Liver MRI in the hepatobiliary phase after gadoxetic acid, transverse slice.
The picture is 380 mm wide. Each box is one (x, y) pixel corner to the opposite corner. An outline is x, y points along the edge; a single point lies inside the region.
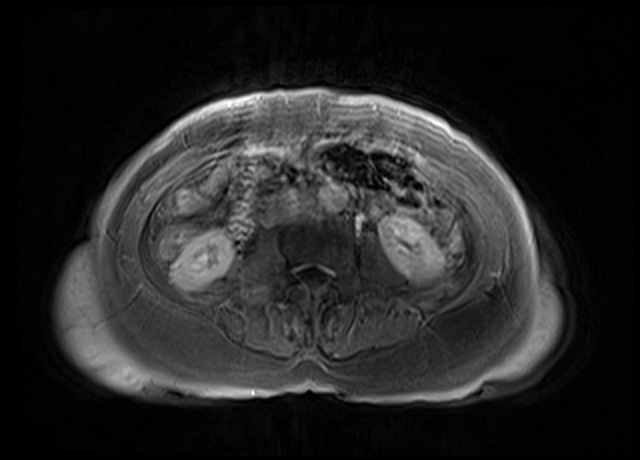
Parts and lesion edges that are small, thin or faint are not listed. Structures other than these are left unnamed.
Right paraspinal muscle group (erector spinae): (279, 340). Left paraspinal muscle group (erector spinae): outline 370,304 389,306 396,314 419,312 419,329 391,345 372,345 345,357 328,357 322,351 322,340 328,337 330,322 348,310 353,312 354,324 363,322 364,308.